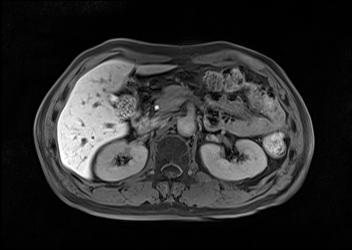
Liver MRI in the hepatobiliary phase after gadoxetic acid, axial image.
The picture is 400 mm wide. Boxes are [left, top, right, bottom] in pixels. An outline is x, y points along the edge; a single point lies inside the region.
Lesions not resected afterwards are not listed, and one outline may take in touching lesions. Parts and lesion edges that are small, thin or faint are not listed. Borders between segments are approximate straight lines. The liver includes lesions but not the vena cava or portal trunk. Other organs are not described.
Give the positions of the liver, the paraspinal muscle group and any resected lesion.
The liver is seen at [57, 59, 135, 177] and [138, 65, 176, 73]. The right paraspinal muscle group occupies [92, 181, 167, 204]. The left paraspinal muscle group lies at [172, 182, 245, 207].